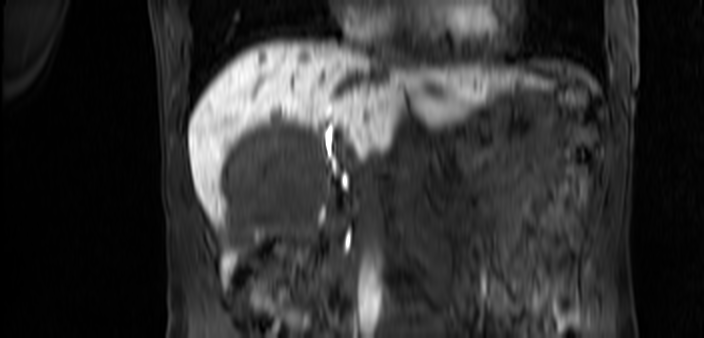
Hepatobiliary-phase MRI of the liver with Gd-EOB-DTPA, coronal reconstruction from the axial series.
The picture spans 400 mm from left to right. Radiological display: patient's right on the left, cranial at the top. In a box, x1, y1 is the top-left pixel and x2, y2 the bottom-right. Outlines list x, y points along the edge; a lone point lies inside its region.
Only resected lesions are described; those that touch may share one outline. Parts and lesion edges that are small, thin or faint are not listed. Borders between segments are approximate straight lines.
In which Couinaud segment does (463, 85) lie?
Segment II.
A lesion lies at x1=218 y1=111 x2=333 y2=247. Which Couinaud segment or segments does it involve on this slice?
Segment V.
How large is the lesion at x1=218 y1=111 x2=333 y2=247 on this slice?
About 87 mm.
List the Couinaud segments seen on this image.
Segments I, II, IV, V and VIII.
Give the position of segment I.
Outline 373,79 384,79 389,85 397,107 397,120 384,152 359,152 354,143 348,141 342,122 346,112 372,88.
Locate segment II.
Outline 449,63 498,63 501,69 540,74 545,88 540,83 513,83 510,89 489,94 480,105 471,105 457,120 439,120 436,126 424,120 410,94 398,110 386,83 393,69 446,69.